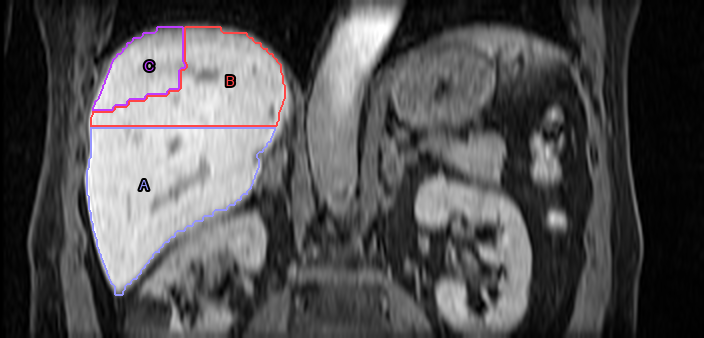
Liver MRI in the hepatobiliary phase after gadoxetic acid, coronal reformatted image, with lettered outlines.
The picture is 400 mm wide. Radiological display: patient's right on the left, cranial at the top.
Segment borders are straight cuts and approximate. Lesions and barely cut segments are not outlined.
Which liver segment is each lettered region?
A: segment VI
B: segment VII
C: segment VIII